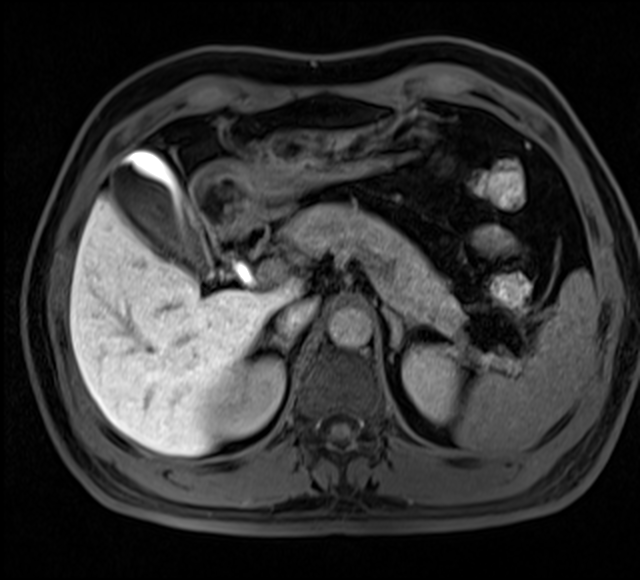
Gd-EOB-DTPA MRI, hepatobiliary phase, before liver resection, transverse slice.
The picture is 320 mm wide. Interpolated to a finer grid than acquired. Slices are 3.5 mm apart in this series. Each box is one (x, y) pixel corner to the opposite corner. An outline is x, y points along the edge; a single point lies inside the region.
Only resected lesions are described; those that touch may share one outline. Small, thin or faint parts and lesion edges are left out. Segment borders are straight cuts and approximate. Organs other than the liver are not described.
Located structures:
- Segment V: (128, 308)
- Segment VI: (163, 406)